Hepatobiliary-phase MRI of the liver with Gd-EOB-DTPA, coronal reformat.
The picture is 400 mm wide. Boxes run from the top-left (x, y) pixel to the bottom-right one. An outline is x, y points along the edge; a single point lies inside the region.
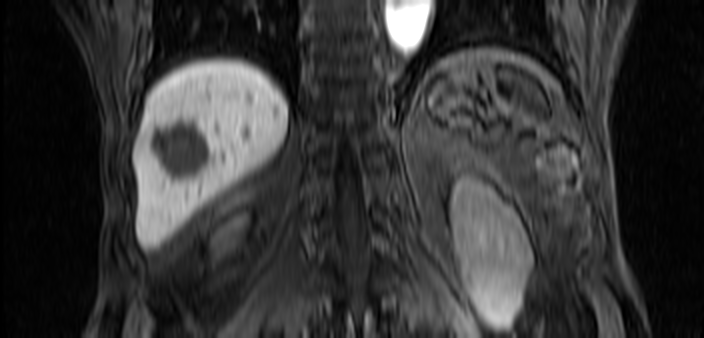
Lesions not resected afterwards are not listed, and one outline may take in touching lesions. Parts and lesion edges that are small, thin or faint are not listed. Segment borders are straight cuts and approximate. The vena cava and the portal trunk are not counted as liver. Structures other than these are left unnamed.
Anatomy and findings:
- Liver: outline 189,58 244,58 254,63 269,75 287,101 287,130 273,157 260,168 241,173 228,189 213,194 191,212 172,237 156,247 143,247 136,230 138,186 132,149 152,93 152,80 162,79 173,69 184,69
- Spleen: outline 501,69 518,69 521,74 527,75 533,85 537,85 543,98 539,101 536,110 529,110 526,105 521,105 518,99 512,98 514,91 504,88 504,85 508,85 510,80 498,77
- Liver lesion: outline 161,121 194,121 207,138 207,167 194,179 184,179 182,184 177,184 175,179 165,179 164,170 158,167 158,159 148,151 152,128 158,127; located in segment VI; 38 mm across on this slice; darker than the surrounding parenchyma